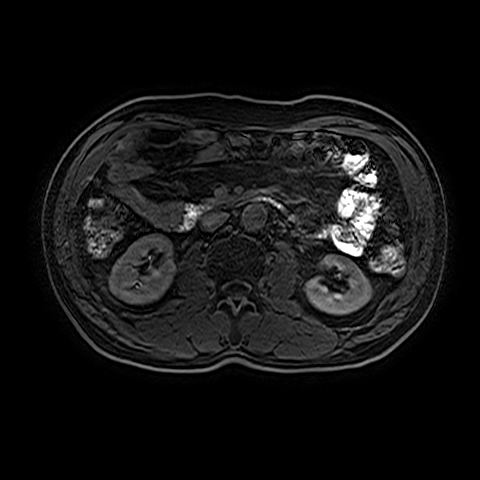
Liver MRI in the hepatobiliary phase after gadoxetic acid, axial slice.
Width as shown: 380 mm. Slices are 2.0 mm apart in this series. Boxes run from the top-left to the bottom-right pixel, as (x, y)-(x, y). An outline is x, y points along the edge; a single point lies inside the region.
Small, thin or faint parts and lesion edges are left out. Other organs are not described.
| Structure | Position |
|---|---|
| right paraspinal musculature | (135, 303)-(231, 356) |
| left paraspinal musculature | (241, 311)-(338, 361) |